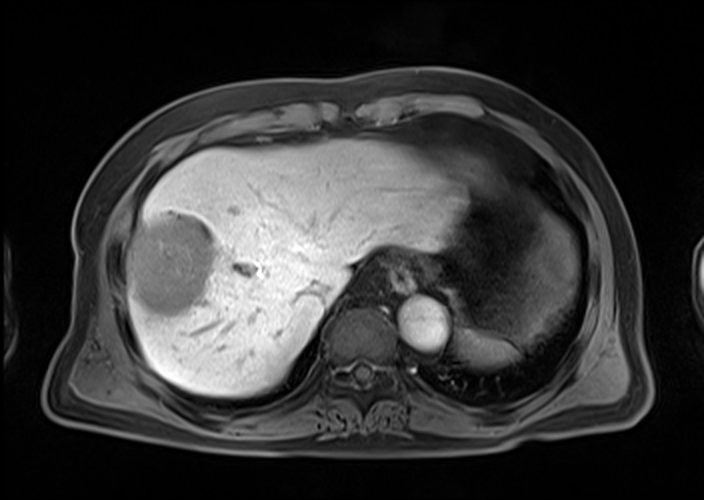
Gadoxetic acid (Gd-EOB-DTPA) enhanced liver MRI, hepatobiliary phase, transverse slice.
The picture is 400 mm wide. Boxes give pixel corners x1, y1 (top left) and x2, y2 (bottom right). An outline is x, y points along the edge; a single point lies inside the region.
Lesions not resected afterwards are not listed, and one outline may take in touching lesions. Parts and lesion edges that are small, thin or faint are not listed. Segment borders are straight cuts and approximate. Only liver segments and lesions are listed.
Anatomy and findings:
- Segment I: x1=324 y1=264 x2=351 y2=305
- Segment II: x1=290 y1=140 x2=455 y2=269
- Segment IV: outline 238,146 277,146 291,150 321,269 138,219 140,206 150,188 172,166 204,150
- Segment VII: outline 304,294 313,294 321,302 319,321 285,371 255,395 212,395 174,385 146,361 138,345 156,336
- Segment VIII: outline 138,220 317,268 323,270 323,277 311,282 311,293 266,303 138,343 126,291 126,248
- Hepatic lesion: x1=128 y1=218 x2=213 y2=317; in segment VIII; measuring 59 mm on this slice; hypointense relative to the liver